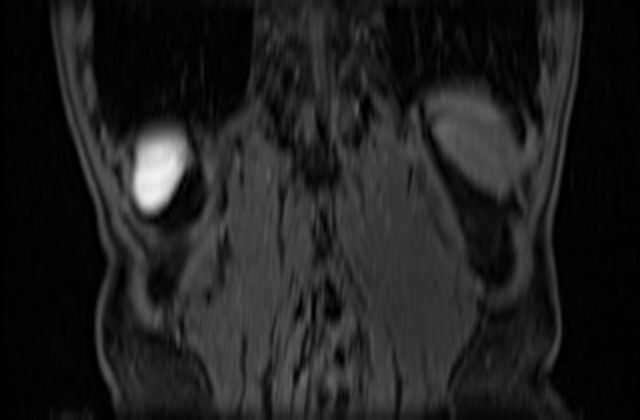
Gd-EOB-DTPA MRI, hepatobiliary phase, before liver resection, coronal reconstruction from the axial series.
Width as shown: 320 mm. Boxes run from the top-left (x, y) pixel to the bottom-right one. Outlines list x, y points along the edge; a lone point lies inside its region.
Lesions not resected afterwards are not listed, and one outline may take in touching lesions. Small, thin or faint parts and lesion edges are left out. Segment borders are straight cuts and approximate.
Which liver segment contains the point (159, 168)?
Couinaud segment VI.
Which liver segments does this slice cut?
Couinaud segment VI.
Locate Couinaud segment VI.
(132, 139) to (187, 216).